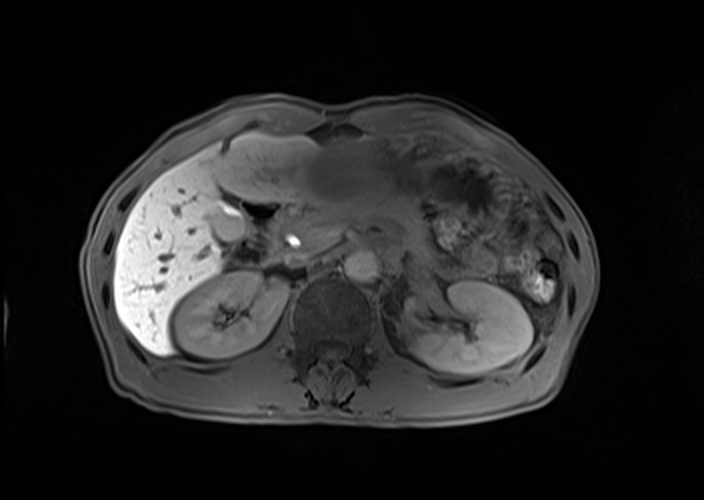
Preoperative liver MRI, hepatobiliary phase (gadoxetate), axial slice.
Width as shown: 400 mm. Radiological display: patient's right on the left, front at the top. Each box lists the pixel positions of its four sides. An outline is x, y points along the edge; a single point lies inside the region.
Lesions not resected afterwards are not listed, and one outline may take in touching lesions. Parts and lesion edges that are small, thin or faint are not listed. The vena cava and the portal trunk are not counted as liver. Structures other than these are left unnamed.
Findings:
- Liver: outline (260, 130) (268, 136) (307, 136) (318, 146) (363, 136) (373, 153) (393, 170) (395, 183) (363, 207) (297, 201) (246, 203) (222, 187) (207, 208) (207, 227) (225, 263) (219, 275) (194, 285) (169, 314) (167, 331) (173, 355) (150, 353) (124, 327) (114, 305) (116, 246) (126, 218) (136, 200) (172, 166) (214, 142) (229, 142) (242, 132)
- Right back muscle group (paraspinal): outline (238, 364) (281, 368) (291, 372) (294, 380) (306, 370) (317, 370) (323, 378) (323, 391) (317, 397) (304, 391) (305, 401) (295, 409) (274, 407) (273, 403) (224, 407) (188, 399) (160, 377) (162, 368) (213, 374)
- Left back muscle group (paraspinal): outline (346, 372) (357, 374) (360, 384) (365, 384) (374, 374) (417, 372) (434, 386) (493, 384) (497, 386) (497, 395) (485, 405) (467, 409) (358, 411) (348, 407) (347, 397) (338, 399) (334, 393) (336, 378)
- Hepatic lesion: outline (356, 136) (369, 140) (373, 155) (387, 168) (389, 175) (380, 179) (367, 195) (347, 203) (341, 199) (320, 201) (312, 197) (300, 181) (304, 160) (324, 144) (335, 144); measuring 51 mm on this slice; darker than the surrounding parenchyma